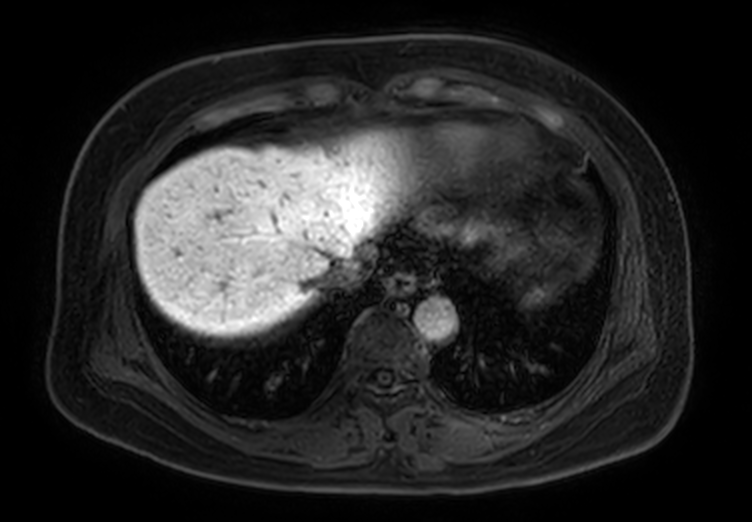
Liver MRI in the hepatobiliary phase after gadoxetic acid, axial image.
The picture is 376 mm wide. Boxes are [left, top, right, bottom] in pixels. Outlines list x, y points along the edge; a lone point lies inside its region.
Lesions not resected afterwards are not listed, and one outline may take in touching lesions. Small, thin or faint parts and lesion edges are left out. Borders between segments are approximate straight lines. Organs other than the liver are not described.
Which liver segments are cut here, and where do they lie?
Segment II is seen at outline 370,132 389,132 401,138 407,156 407,179 397,205 354,243 336,146 345,146. Segment IV occupies outline 266,146 337,150 353,238 349,255 328,255 324,259 216,151 259,150. Segment VII lies at outline 144,278 297,280 303,282 309,297 267,327 229,335 204,333 168,315 148,291. Segment VIII occupies outline 208,150 215,150 327,260 321,273 305,281 142,277 136,247 136,212 144,192 178,164.
No lesion that was later resected is cut by this slice.